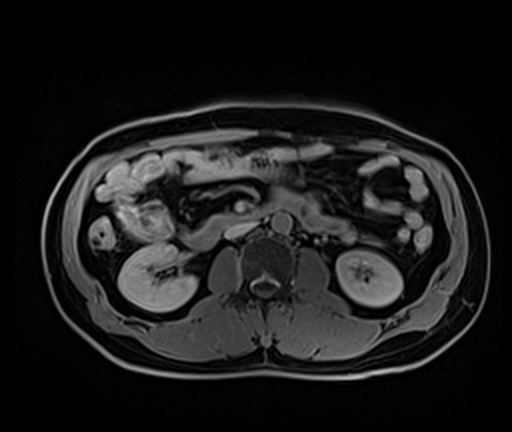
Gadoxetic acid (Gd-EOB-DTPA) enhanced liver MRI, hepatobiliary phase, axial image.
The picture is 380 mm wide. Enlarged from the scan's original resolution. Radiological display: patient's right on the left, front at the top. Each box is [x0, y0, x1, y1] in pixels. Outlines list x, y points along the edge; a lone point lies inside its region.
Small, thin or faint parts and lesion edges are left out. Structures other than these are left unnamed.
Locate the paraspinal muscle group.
The right paraspinal muscle group lies at outline 230,306 236,310 243,308 246,312 259,314 261,337 256,335 251,340 251,351 210,357 201,361 186,361 164,351 152,337 152,332 158,328 201,322 227,310. The left paraspinal muscle group is seen at outline 296,302 309,304 320,312 375,326 379,328 379,333 365,349 337,361 316,361 313,355 307,359 284,355 276,349 278,340 270,326 276,310 291,310.